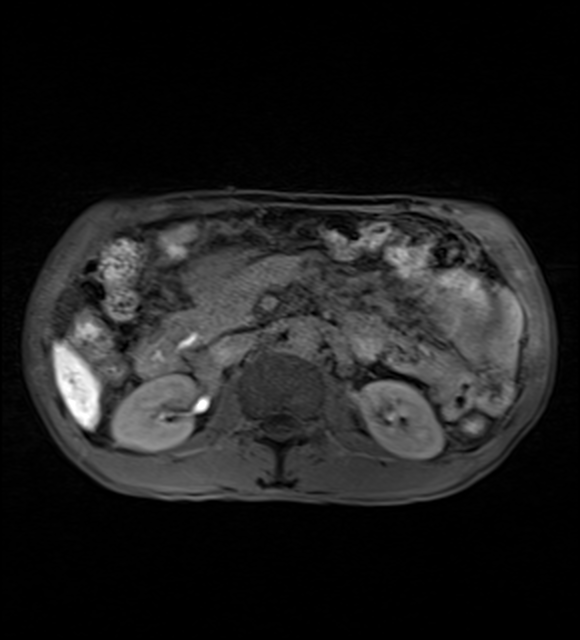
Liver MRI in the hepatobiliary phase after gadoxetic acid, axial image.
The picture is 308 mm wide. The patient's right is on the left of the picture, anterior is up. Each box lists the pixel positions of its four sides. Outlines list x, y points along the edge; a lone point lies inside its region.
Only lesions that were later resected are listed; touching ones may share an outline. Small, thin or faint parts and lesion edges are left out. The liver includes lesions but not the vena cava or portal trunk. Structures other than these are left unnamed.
Liver: outline (58, 346) (69, 350) (83, 364) (97, 386) (97, 415) (89, 427) (76, 419) (60, 389) (54, 365) (54, 350). The right back muscle group (paraspinal) lies at (227, 465). The left back muscle group (paraspinal) is seen at (329, 470).
This slice passes through no resected lesion.